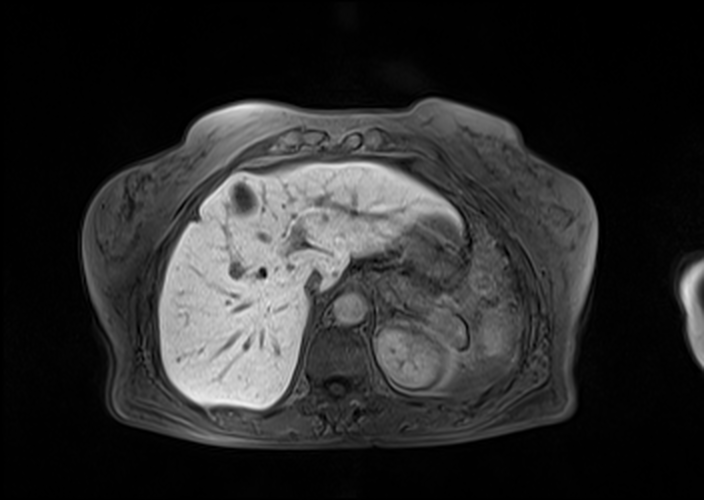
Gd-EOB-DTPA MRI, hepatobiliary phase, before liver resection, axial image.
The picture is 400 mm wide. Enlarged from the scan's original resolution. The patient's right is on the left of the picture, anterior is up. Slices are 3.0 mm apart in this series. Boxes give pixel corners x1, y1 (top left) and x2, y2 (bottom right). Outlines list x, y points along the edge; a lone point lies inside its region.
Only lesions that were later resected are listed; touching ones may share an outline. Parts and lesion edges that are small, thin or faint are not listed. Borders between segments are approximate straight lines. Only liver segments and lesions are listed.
Couinaud segment I: outline 304,248 315,248 320,252 345,260 345,269 341,272 341,277 334,281 329,289 320,291 320,284 324,276 317,267 307,271 302,271 298,267 294,257 294,250 303,250. Couinaud segment II lies at x1=296 y1=162 x2=461 y2=263. Couinaud segment IV: outline 286,166 295,166 295,171 299,172 311,237 315,238 313,245 303,231 298,231 293,245 284,247 210,197 232,172 265,174. Couinaud segment VII: outline 302,280 309,298 307,321 303,335 299,336 299,359 295,360 293,375 277,399 265,407 202,403 172,383 162,361 160,336. Couinaud segment VIII occupies outline 208,196 291,250 297,267 305,275 301,281 160,335 158,304 168,258 184,228 192,222 202,223 198,210.
This slice passes through no resected lesion.